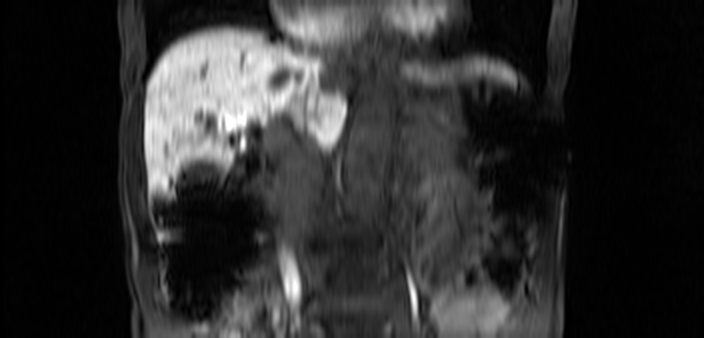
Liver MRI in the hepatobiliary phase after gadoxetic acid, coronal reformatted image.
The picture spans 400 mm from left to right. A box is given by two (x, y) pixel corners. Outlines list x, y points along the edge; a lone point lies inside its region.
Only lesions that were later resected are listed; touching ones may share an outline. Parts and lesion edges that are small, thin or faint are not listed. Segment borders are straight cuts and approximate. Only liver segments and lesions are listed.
{"segment 1": "outline (317, 89) (341, 95) (347, 107) (345, 125) (330, 152) (321, 152) (308, 128) (297, 126) (290, 120) (290, 112) (284, 110) (285, 105) (305, 90)", "segment 2": "outline (313, 63) (320, 63) (321, 67) (325, 70) (324, 73) (317, 73) (315, 75) (316, 79) (344, 79) (347, 88) (343, 89) (341, 94) (334, 94) (332, 89) (319, 89) (312, 72)", "segment 4": "outline (270, 48) (275, 48) (277, 53) (294, 53) (297, 58) (318, 58) (319, 62) (311, 64) (317, 88) (305, 89) (287, 105) (282, 93) (284, 85) (276, 77) (274, 64) (270, 61)", "segment 5": "outline (146, 127) (229, 127) (233, 162) (228, 168) (193, 163) (177, 175) (175, 194) (159, 194) (153, 202) (153, 220) (163, 223) (168, 237) (156, 236) (148, 215) (148, 170) (142, 146)", "segment 8": "outline (205, 26) (248, 26) (251, 32) (259, 33) (269, 48) (275, 77) (283, 85) (281, 93) (285, 96) (285, 104) (281, 114) (271, 115) (266, 126) (143, 126) (144, 85) (154, 64) (173, 42) (188, 37) (191, 32) (202, 32)"}